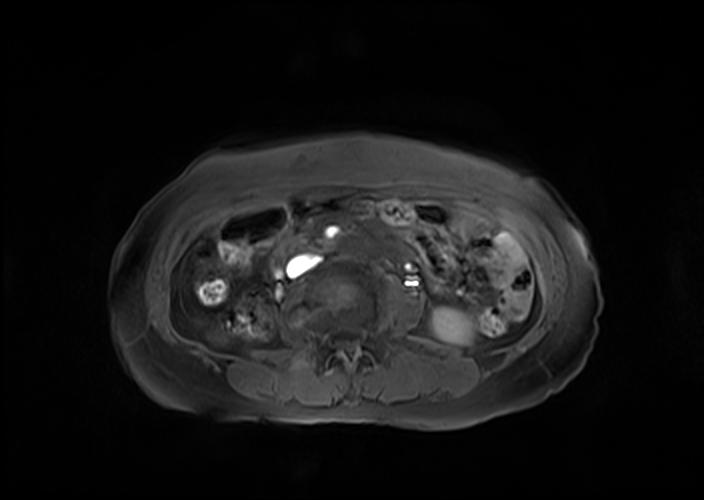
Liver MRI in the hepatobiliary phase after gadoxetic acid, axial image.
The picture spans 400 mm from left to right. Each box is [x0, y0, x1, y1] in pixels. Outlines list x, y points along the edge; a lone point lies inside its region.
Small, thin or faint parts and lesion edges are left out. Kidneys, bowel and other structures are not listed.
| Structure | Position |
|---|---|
| right paraspinal muscle group | [228, 360, 345, 405] |
| left paraspinal muscle group | [360, 350, 475, 403] |